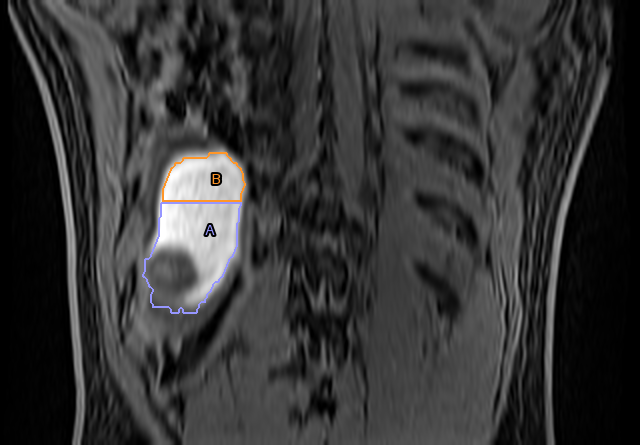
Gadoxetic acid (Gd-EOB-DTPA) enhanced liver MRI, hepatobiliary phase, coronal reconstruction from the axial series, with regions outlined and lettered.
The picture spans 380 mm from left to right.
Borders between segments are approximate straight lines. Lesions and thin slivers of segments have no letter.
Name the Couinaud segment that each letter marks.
A: S6
B: S7